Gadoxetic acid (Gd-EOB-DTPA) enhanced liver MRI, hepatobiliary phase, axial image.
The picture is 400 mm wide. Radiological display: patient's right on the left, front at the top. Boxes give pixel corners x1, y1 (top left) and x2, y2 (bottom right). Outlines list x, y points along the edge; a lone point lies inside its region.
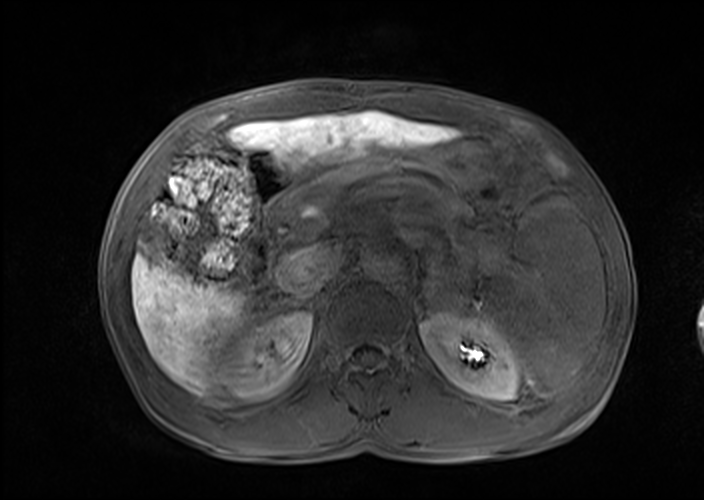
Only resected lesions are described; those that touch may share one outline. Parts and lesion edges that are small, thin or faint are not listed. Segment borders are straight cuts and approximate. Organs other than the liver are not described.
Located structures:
- Segment III: (337, 137)
- Segment V: (159, 294)
- Segment VI: (186, 351)
This slice passes through no resected lesion.